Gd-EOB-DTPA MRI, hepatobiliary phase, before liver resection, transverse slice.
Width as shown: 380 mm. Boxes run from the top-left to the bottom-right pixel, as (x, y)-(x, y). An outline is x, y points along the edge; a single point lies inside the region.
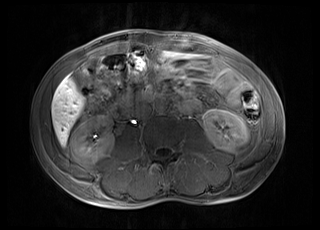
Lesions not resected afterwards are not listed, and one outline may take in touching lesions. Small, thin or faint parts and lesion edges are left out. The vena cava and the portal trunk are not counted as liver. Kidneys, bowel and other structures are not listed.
Located structures:
- Liver: (52, 78)-(81, 145)
- Right back muscle group (paraspinal): (95, 166)-(157, 199)
- Left back muscle group (paraspinal): (173, 163)-(228, 193)
No resected lesion lies on this slice.